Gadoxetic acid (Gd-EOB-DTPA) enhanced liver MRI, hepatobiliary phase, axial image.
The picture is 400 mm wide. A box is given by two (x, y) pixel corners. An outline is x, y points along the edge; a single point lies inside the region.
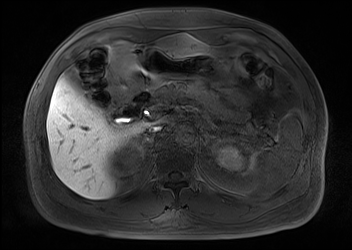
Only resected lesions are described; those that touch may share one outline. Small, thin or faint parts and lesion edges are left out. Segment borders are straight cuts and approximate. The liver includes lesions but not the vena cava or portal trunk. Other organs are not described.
{"liver": "outline (61, 76) (67, 78) (76, 91) (96, 106) (102, 113) (106, 122) (111, 126) (117, 129) (124, 129) (135, 124) (140, 124) (144, 127) (142, 130) (133, 132) (130, 136) (122, 140) (108, 155) (106, 166) (113, 179) (115, 187) (114, 192) (108, 197) (91, 199) (77, 193) (57, 175) (54, 169) (49, 150) (46, 123) (50, 98) (55, 84)", "spleen": "(260, 117)-(301, 187)", "right paraspinal muscle group": "outline (151, 185) (151, 190) (156, 196) (158, 196) (161, 192) (168, 192) (172, 196) (173, 201) (171, 202) (171, 204) (166, 204) (162, 211) (158, 214) (153, 216) (133, 217) (115, 215) (107, 211) (109, 208) (132, 202)", "left paraspinal muscle group": "(208, 202)"}